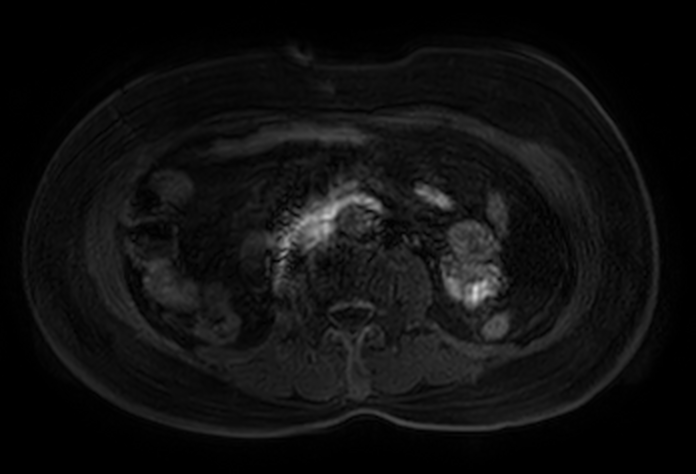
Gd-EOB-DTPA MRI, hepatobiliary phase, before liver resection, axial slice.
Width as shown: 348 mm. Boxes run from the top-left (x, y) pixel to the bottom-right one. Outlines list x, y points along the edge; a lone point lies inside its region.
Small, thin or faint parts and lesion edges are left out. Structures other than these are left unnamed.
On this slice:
- Right back muscle group (paraspinal): (230, 338) to (345, 399)
- Left back muscle group (paraspinal): (370, 334) to (473, 391)